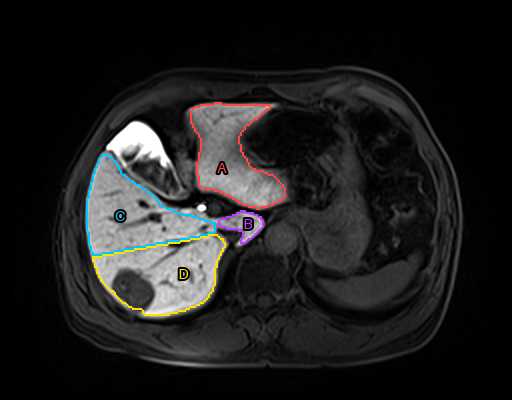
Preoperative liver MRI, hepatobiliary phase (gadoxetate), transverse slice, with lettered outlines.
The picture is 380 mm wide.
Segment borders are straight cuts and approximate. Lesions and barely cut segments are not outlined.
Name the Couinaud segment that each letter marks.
A: segment III
B: segment I
C: segment VIII
D: segment VII